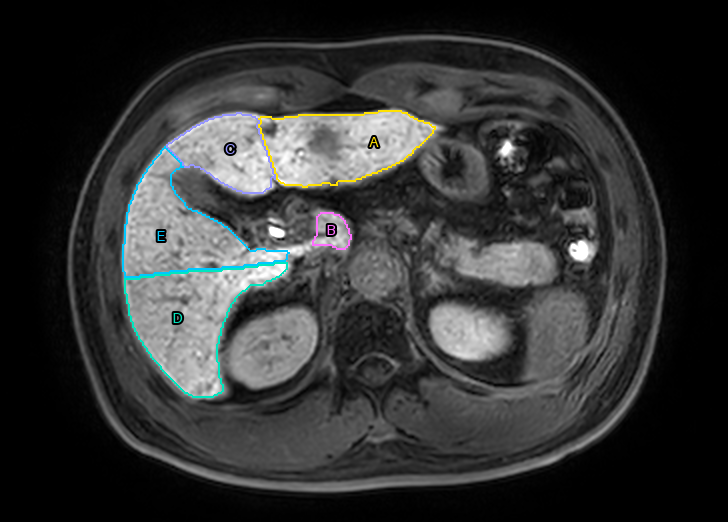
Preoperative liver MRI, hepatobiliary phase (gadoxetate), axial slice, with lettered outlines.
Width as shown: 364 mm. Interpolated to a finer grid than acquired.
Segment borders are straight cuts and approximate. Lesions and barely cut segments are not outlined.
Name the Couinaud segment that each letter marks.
A: segment III
B: segment I
C: segment IV
D: segment VI
E: segment V